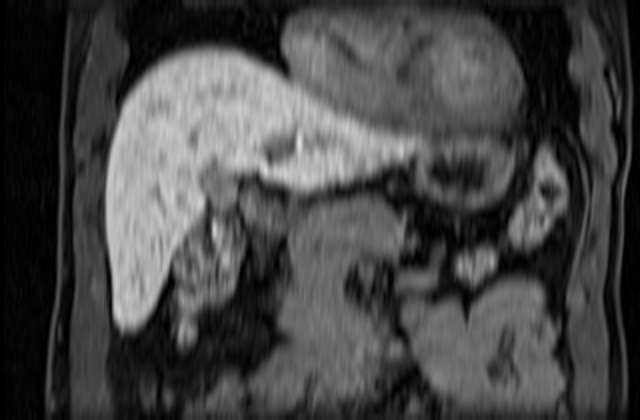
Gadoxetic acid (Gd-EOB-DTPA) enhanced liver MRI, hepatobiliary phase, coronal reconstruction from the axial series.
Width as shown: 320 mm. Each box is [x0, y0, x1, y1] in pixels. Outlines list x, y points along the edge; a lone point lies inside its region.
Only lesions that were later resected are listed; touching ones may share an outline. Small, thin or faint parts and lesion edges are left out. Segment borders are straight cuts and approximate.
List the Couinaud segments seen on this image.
Segments II, III, IV, V and VIII.
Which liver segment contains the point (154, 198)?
Segment V (right anterior section, inferior).
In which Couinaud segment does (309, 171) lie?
Segment III (left lateral section, inferior).
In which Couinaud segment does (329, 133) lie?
Segment II (left lateral section, superior).
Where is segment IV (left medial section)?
Outline 235,55 250,56 259,70 268,70 281,91 315,99 309,131 295,141 295,159 269,160 270,174 258,167 221,167 218,141 206,124 214,117 204,99 214,89 216,57.